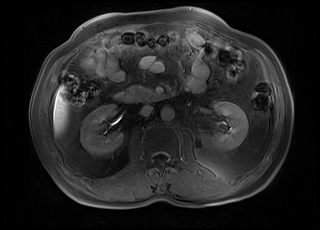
Preoperative liver MRI, hepatobiliary phase (gadoxetate), axial slice.
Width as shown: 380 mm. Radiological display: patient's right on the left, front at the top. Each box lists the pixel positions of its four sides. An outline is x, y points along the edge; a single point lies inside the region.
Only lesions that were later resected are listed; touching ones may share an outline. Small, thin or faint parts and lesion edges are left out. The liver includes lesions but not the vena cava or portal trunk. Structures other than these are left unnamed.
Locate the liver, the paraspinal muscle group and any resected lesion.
The liver lies at outline (59, 87) (63, 88) (61, 92) (61, 99) (65, 105) (65, 122) (63, 128) (59, 132) (56, 132) (54, 127) (54, 100) (56, 98). The right paraspinal muscle group occupies outline (136, 172) (154, 174) (156, 179) (153, 185) (151, 186) (151, 193) (148, 196) (134, 199) (108, 197) (93, 189) (93, 185) (97, 182) (122, 178). The left paraspinal muscle group lies at outline (179, 171) (195, 173) (202, 177) (225, 182) (230, 186) (230, 188) (226, 192) (216, 195) (180, 197) (169, 191) (169, 186) (171, 184) (165, 181) (167, 172).
No lesion that was later resected is cut by this slice.